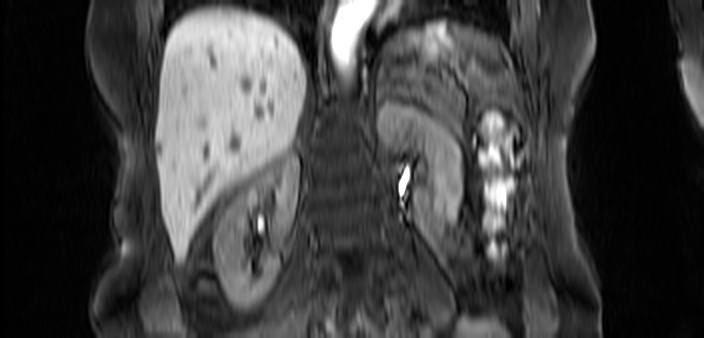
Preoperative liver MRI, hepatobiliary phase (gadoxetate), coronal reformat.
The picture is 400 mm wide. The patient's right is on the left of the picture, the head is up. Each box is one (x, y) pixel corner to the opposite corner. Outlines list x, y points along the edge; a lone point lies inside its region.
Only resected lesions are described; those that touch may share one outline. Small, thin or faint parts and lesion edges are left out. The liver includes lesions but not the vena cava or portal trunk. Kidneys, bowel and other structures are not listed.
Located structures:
- Liver: (154, 5) to (305, 258)
- Spleen: outline 453,26 472,26 473,30 480,32 485,40 491,43 493,48 497,48 497,56 501,61 481,62 472,52 467,52 465,47 460,46 458,38 454,35